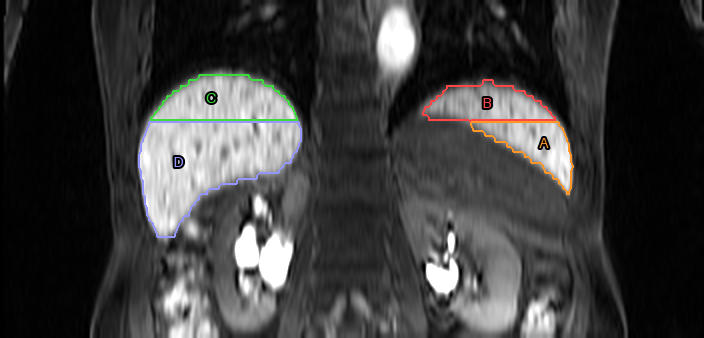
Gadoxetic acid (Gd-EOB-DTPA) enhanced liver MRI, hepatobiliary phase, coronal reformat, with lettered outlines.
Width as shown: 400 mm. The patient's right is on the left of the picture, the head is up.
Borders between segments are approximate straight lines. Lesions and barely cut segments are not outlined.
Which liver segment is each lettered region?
A: Couinaud segment III
B: Couinaud segment II
C: Couinaud segment VII
D: Couinaud segment VI